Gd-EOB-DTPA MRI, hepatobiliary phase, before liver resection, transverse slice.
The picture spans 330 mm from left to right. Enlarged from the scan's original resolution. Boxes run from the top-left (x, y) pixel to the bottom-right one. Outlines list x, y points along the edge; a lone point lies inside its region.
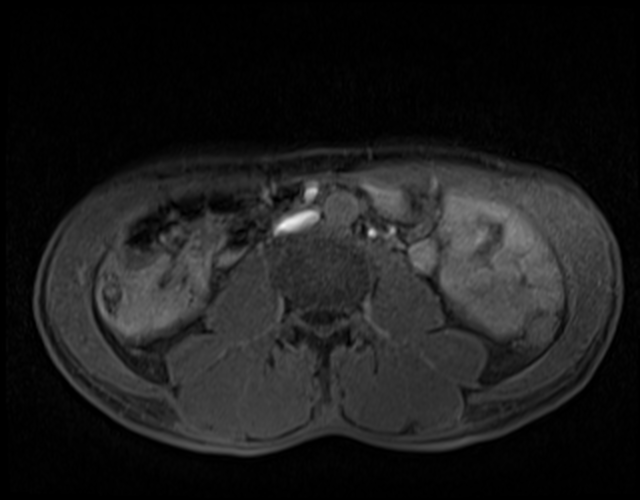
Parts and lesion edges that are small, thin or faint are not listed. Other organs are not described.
Right paraspinal musculature: (241, 397). The left paraspinal musculature occupies (342, 354) to (465, 433).